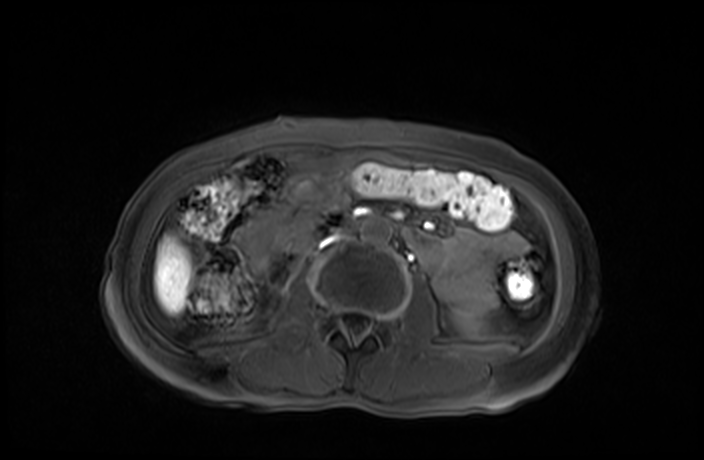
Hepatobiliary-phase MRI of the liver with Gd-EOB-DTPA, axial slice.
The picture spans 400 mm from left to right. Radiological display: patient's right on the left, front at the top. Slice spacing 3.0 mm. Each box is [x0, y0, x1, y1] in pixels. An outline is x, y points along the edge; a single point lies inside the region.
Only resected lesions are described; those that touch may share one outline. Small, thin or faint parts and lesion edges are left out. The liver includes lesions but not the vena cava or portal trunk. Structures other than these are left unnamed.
Located structures:
- Liver: outline 168,236 181,246 189,258 185,299 183,307 177,313 164,311 154,291 156,252 160,242
- Right paraspinal musculature: (313, 371)
- Left paraspinal musculature: outline 386,348 404,356 477,358 487,364 489,379 477,393 466,393 465,397 414,395 382,399 366,391 358,379 358,372 362,358 369,358 376,350
This slice passes through no resected lesion.